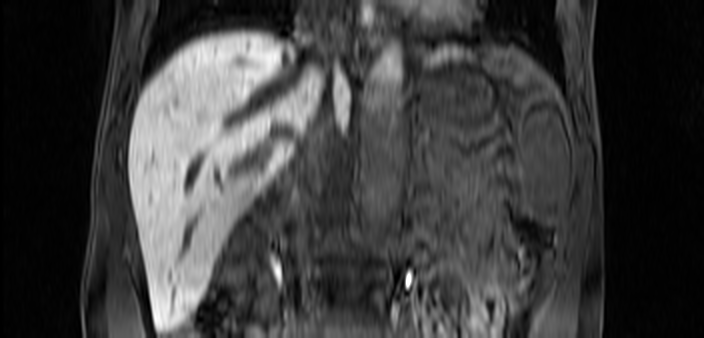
Liver MRI in the hepatobiliary phase after gadoxetic acid, coronal reconstruction from the axial series.
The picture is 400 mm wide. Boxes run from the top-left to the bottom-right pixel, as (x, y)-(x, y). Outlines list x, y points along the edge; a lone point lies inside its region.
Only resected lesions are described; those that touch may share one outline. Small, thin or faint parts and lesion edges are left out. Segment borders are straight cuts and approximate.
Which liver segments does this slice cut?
Segments I, V, VI, VII and VIII.
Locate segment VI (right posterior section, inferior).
Outline (132, 195) (150, 195) (151, 204) (159, 211) (188, 211) (191, 217) (205, 217) (205, 220) (195, 221) (192, 226) (138, 226) and outline (167, 269) (172, 269) (175, 275) (182, 275) (183, 285) (200, 285) (201, 289) (149, 290) (148, 280) (162, 280) and outline (241, 137) (295, 138) (289, 162) (275, 170) (275, 178) (269, 180) (263, 194) (244, 194) (246, 180) (235, 179) (232, 173) (210, 172) (217, 164) (226, 162) (224, 149) (218, 143) (238, 143).
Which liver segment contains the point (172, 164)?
Segment V (right anterior section, inferior).
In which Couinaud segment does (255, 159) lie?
Segment VI (right posterior section, inferior).
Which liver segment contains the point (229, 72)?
Segment VII (right posterior section, superior).